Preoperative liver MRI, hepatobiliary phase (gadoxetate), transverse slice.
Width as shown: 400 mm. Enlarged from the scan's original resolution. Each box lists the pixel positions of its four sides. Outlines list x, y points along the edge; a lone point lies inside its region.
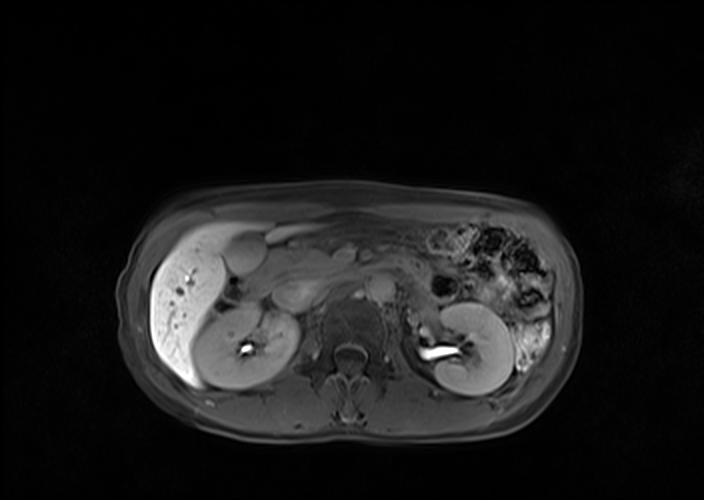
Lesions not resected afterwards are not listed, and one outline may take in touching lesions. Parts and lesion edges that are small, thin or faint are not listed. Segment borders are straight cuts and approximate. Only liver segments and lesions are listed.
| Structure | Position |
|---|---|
| segment 3 | outline (296, 224) (315, 224) (315, 227) (313, 229) (300, 231) (299, 233) (290, 233) (289, 235) (284, 235) (281, 239) (278, 239) (273, 243) (268, 243) (266, 241) (266, 232) (271, 232) (278, 226) (295, 226) |
| segment 4 | outline (220, 222) (249, 222) (250, 224) (269, 224) (269, 227) (267, 229) (250, 229) (249, 231) (232, 231) (231, 229) (224, 229) (220, 225) |
| segment 5 | outline (210, 222) (219, 222) (224, 230) (239, 232) (239, 235) (225, 252) (225, 285) (203, 314) (203, 323) (189, 342) (189, 359) (170, 367) (162, 361) (152, 343) (152, 280) (174, 248) (192, 230) |
| segment 6 | outline (188, 360) (191, 360) (191, 365) (195, 368) (195, 375) (205, 384) (205, 387) (192, 387) (191, 385) (188, 385) (172, 369) (172, 366) (177, 366) (178, 364) (187, 362) |
No lesion that was later resected is cut by this slice.